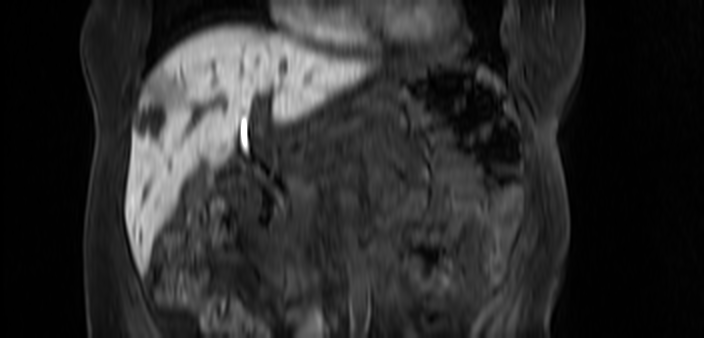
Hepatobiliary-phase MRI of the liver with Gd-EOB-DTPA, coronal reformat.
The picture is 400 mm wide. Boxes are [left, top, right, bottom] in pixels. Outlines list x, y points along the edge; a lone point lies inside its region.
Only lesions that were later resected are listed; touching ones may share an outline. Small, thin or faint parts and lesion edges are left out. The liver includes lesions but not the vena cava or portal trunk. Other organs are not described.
Liver: outline 221,21 252,21 259,32 298,42 303,53 373,67 297,120 272,120 274,96 255,94 225,162 193,168 179,180 175,209 151,239 141,279 126,220 132,112 170,48. The focal liver lesion lies at [136, 100, 167, 142], longest diameter 25 mm here, hypointense to the surrounding liver.